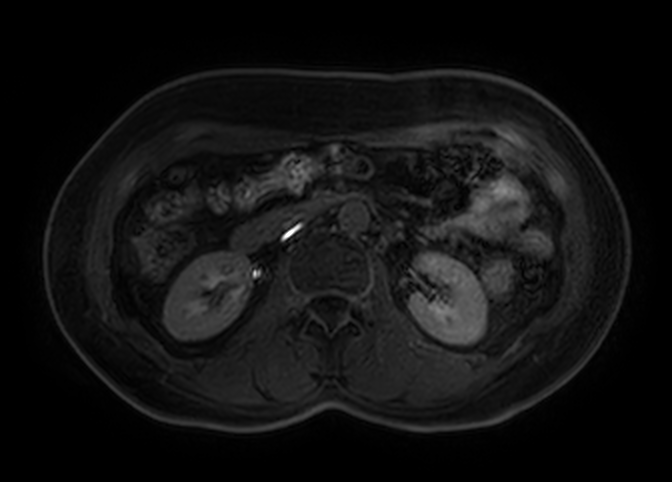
Liver MRI in the hepatobiliary phase after gadoxetic acid, transverse slice.
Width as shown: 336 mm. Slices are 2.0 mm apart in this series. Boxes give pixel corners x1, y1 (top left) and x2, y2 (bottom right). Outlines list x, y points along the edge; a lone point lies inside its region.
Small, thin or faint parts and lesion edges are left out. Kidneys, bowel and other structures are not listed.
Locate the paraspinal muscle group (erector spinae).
The right paraspinal muscle group (erector spinae) is seen at outline 302,342 307,342 319,358 317,371 309,374 315,386 311,393 285,401 268,399 263,405 244,405 208,397 198,389 200,376 208,368 248,346. The left paraspinal muscle group (erector spinae) occupies outline 360,340 399,340 463,358 475,370 471,389 457,399 429,405 376,401 354,389 350,378 344,375 348,348.